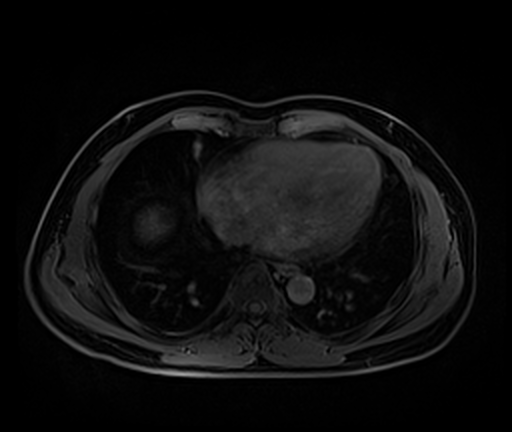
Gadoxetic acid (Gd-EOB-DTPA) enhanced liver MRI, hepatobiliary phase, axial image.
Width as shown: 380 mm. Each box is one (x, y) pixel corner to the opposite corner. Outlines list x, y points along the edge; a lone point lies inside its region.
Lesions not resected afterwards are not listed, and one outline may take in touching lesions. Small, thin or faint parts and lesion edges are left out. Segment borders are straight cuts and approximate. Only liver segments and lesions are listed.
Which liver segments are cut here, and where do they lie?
Segment VIII (right anterior section, superior) lies at (155, 223). The liver lesion occupies (158, 210) to (173, 225), lying in segment VIII, 13 mm across on this slice, hypointense relative to the liver.